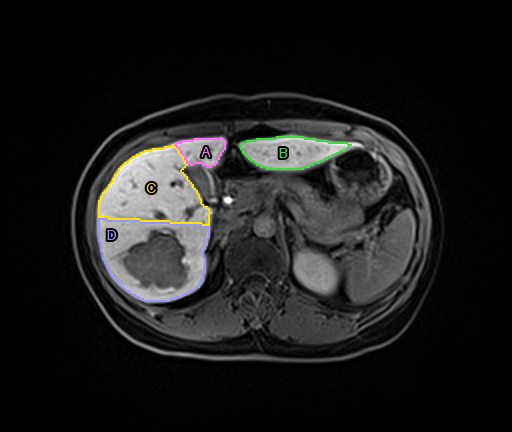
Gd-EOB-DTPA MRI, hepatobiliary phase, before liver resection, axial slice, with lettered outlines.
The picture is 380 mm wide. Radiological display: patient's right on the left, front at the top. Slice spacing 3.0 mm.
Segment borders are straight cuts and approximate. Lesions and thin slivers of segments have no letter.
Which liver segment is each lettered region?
A: segment 4
B: segment 3
C: segment 5
D: segment 6